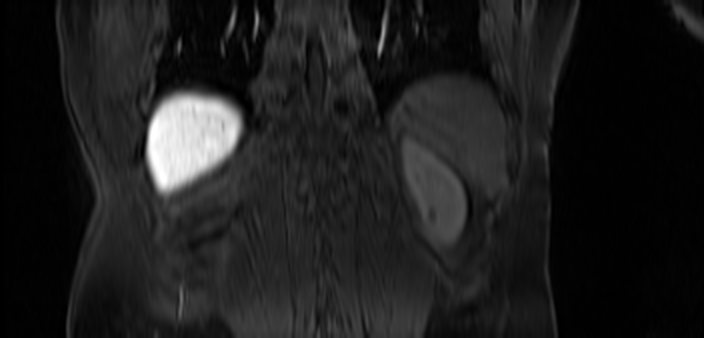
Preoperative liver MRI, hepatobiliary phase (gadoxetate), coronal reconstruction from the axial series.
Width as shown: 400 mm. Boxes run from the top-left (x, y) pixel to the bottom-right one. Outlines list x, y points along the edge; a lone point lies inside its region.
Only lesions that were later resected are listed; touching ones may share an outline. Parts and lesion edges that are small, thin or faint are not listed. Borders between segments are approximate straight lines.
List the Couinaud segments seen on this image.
S6 and S7.
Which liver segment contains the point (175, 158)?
S6.
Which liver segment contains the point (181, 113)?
S7.